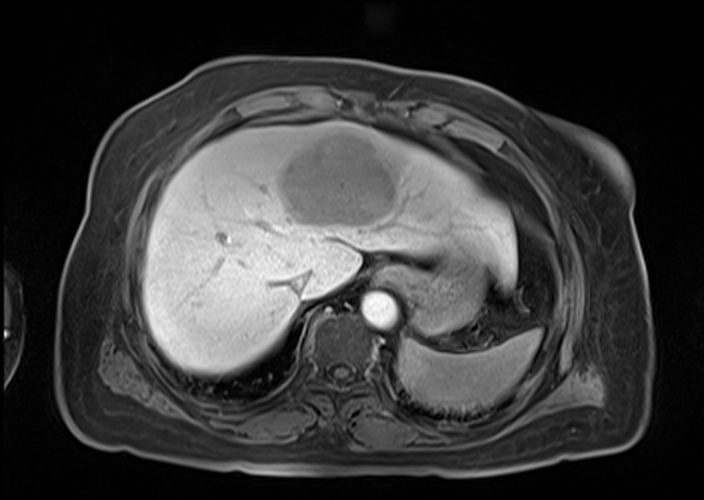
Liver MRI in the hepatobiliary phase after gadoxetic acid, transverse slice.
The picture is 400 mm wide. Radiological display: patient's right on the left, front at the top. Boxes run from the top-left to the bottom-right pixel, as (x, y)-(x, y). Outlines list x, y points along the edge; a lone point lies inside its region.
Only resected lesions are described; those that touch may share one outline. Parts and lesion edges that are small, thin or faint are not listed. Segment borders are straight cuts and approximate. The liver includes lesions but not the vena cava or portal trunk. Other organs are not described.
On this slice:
- Liver: (142, 122)-(517, 373)
- Spleen: (400, 334)-(537, 407)
- Lesion: (276, 126)-(393, 227); lying in S2 with extension into S4; measuring 68 mm on this slice; hypointense relative to the liver